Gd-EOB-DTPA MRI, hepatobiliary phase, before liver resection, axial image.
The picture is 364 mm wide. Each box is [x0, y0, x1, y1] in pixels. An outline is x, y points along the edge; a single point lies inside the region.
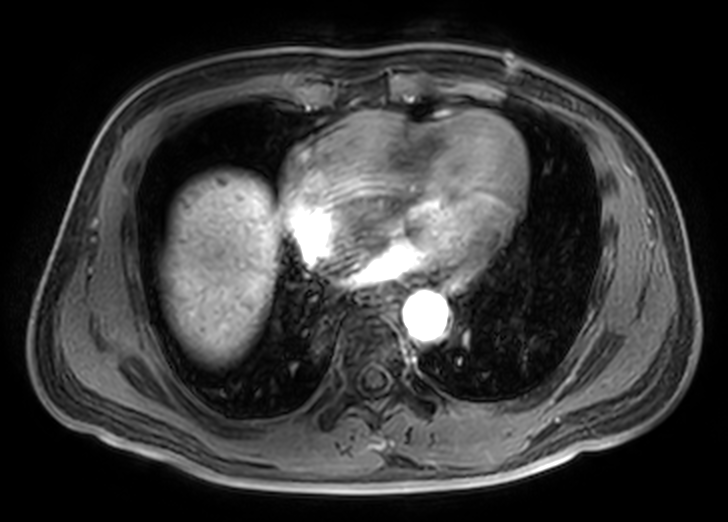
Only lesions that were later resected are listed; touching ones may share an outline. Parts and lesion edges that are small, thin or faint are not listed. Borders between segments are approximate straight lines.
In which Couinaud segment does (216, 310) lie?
Segment VII.
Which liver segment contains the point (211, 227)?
Segment VIII.
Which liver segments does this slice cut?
Segments IV, VII and VIII.
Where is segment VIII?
Outline 208,180 275,216 275,257 166,273 176,206 188,188.